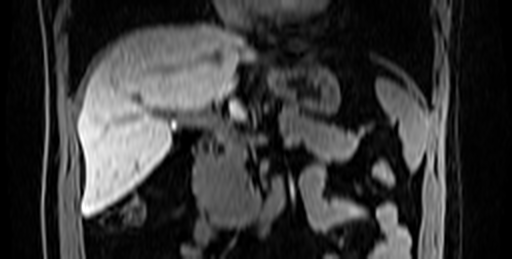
Gd-EOB-DTPA MRI, hepatobiliary phase, before liver resection, coronal reformatted image.
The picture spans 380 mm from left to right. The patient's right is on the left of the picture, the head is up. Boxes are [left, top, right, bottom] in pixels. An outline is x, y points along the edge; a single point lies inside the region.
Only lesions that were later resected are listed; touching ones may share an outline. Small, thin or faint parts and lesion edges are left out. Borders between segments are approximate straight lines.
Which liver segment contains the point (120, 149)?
Segment V.
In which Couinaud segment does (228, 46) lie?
Segment IV.
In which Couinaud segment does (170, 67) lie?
Segment VIII.
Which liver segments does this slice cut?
Segments I, IV, V and VIII.